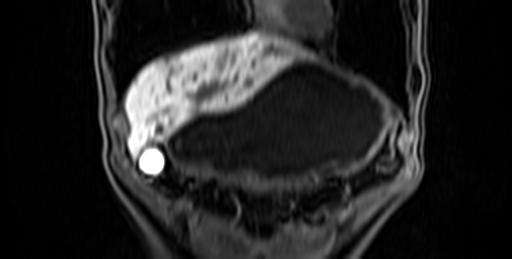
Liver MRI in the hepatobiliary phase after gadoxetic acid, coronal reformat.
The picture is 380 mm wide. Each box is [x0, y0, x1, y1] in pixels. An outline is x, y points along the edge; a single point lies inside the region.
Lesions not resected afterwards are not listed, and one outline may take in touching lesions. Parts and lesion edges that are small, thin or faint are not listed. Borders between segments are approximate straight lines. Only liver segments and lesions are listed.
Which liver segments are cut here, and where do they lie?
Segment II lies at outline 209,36 292,36 294,40 300,40 307,49 319,53 321,59 294,60 292,64 278,68 267,78 265,83 268,88 220,88 218,84 207,84 204,88 204,41. Segment III occupies outline 219,89 257,89 257,91 243,102 245,108 231,108 229,112 198,112 199,109 204,108 204,97 212,97. Segment IV: outline 201,40 203,88 193,95 203,97 203,108 199,108 185,124 175,124 152,137 135,157 132,86 136,83 136,74 142,73 156,57 168,57 176,49 198,45. Segment V occupies outline 133,125 133,156 135,158 135,164 130,156 130,146 128,142 124,140 124,138 128,136 128,130 130,130. Segment VIII occupies outline 135,77 135,83 131,86 133,90 133,112 129,113 128,110 124,108 124,102 122,98 130,91 130,82.
This slice passes through no resected lesion.